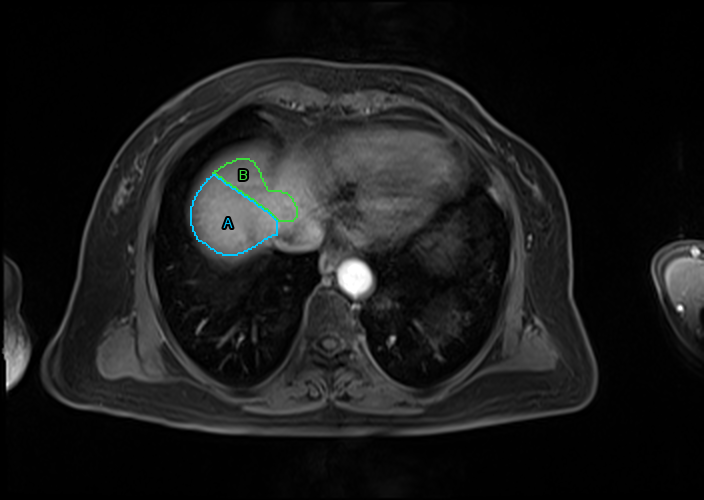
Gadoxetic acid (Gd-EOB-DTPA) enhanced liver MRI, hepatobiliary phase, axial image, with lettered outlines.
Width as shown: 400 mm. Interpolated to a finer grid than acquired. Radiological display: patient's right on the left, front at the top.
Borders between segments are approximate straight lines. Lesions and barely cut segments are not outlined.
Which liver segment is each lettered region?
A: segment VIII
B: segment IV